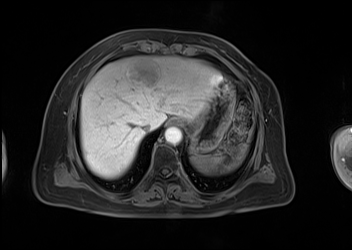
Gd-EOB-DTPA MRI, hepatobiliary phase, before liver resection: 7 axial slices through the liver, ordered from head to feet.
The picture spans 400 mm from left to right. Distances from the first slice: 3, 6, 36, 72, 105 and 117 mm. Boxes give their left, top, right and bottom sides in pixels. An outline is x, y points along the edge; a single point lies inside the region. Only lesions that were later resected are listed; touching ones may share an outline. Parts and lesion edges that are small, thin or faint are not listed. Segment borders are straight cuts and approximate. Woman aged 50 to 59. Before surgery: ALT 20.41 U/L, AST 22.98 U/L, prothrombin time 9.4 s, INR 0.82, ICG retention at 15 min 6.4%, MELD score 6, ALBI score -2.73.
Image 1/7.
Shows Couinaud segments I, II, IV, VII and VIII. Focal liver lesion at left=126, top=58, right=158, bottom=86, located in Couinaud segment IV with extension into Couinaud segment II, 38 mm across on this slice.
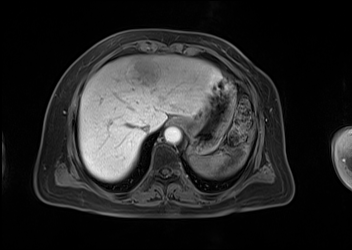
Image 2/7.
Shows Couinaud segments I, II, IV, VII and VIII. Focal liver lesion at left=125, top=57, right=158, bottom=86, in Couinaud segment IV, extending into Couinaud segment II, longest diameter 40 mm here.
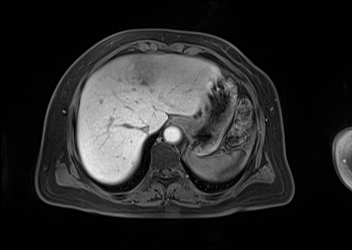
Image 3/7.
Shows Couinaud segments I, II, IV, VII and VIII. Focal liver lesion at left=126, top=56, right=158, bottom=87, lying in Couinaud segment IV, partly also Couinaud segment II, measuring 39 mm on this slice.
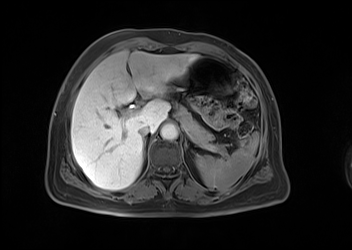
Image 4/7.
Shows Couinaud segments I, III, IV, V and VI.
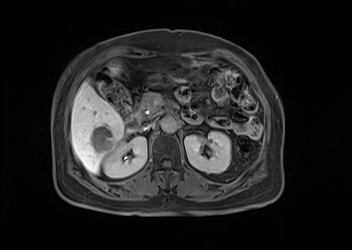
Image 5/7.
Shows Couinaud segments V and VI.
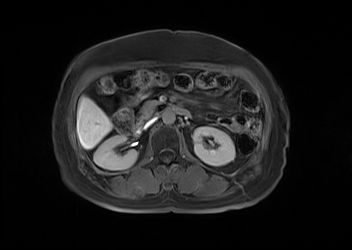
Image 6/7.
Shows the liver.
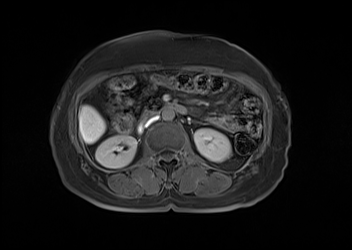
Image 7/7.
Shows the liver.
Overall: focal liver lesion in Couinaud segment IV with extension into Couinaud segment II, up to 40 mm across; later resected. Pathology result on record: hepatocellular carcinoma.
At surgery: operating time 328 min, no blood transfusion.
Outcome: no grade B/C post-hepatectomy liver failure.